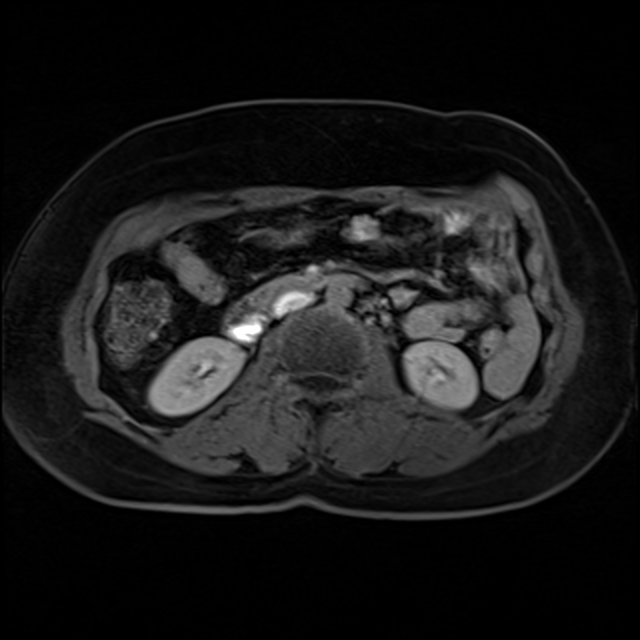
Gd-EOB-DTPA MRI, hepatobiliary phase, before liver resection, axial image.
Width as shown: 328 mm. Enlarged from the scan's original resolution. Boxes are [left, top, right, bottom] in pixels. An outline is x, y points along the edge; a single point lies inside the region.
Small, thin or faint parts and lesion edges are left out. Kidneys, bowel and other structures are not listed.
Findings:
- Right back muscle group (paraspinal): outline 260,404 283,410 301,426 299,453 286,457 281,471 264,471 245,449 233,452 239,460 233,469 210,471 180,459 164,445 164,436 178,428 213,420 230,408
- Left back muscle group (paraspinal): outline 360,410 373,410 402,420 469,426 475,432 475,443 455,463 427,473 398,473 396,464 390,463 375,473 348,475 332,465 318,443 318,434 328,420 345,418